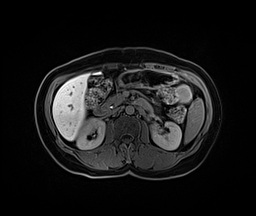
Gd-EOB-DTPA MRI, hepatobiliary phase, before liver resection, axial image.
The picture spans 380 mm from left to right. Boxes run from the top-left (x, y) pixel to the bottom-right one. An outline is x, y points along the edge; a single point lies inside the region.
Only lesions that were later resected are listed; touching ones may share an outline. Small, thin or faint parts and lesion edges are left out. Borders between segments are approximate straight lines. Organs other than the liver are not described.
Segment V (right anterior section, inferior) is seen at outline 84,74 87,75 86,87 83,94 84,110 53,108 54,99 59,89 69,80. Segment VI (right posterior section, inferior) occupies outline 53,109 84,111 84,116 73,139 69,140 61,134 53,117.